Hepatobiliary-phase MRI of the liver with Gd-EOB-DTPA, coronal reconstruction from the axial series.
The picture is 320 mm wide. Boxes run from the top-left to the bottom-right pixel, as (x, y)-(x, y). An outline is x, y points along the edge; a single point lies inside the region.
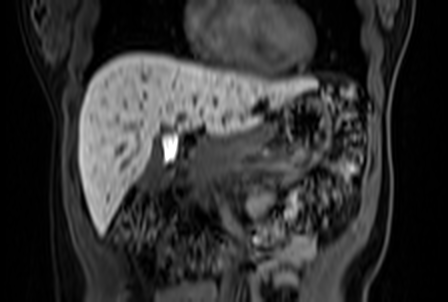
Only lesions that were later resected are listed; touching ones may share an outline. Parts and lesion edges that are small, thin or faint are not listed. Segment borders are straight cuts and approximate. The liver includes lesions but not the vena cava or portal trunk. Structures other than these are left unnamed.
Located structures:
- Liver: outline (120, 55) (165, 55) (218, 71) (248, 71) (265, 80) (315, 76) (317, 86) (299, 91) (277, 112) (267, 112) (262, 121) (237, 133) (210, 133) (205, 121) (190, 129) (160, 121) (143, 170) (125, 189) (100, 233) (82, 183) (80, 114) (90, 80)